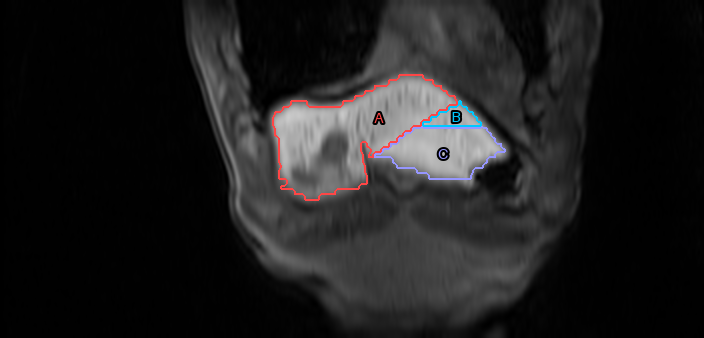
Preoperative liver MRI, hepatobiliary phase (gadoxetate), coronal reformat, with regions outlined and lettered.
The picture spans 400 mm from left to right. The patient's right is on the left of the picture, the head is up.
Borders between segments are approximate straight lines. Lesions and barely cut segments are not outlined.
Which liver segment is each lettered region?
A: segment IV (left medial section)
B: segment II (left lateral section, superior)
C: segment III (left lateral section, inferior)